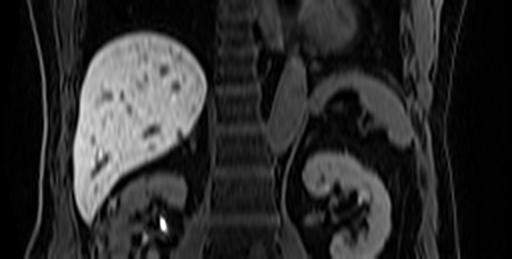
Gd-EOB-DTPA MRI, hepatobiliary phase, before liver resection, coronal reformatted image.
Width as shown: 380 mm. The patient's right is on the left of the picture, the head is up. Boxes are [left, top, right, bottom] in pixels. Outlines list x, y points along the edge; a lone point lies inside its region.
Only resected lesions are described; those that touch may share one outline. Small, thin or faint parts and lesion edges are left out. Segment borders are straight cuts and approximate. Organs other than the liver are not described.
Located structures:
- Segment VI: outline 80,105 200,105 201,108 191,128 166,153 160,153 158,157 143,161 134,169 121,173 107,191 103,201 99,203 91,221 87,222 78,209 74,193 74,142
- Segment VII: [80, 32, 205, 105]